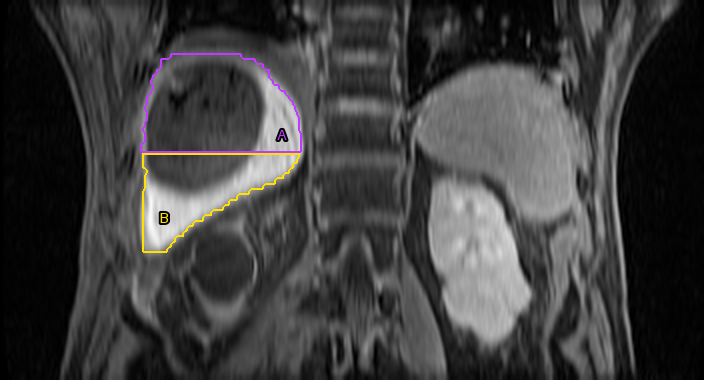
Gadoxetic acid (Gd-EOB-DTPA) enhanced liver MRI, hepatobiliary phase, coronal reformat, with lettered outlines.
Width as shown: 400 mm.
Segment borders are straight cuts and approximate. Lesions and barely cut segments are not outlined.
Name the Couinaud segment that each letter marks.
A: segment VII
B: segment VI